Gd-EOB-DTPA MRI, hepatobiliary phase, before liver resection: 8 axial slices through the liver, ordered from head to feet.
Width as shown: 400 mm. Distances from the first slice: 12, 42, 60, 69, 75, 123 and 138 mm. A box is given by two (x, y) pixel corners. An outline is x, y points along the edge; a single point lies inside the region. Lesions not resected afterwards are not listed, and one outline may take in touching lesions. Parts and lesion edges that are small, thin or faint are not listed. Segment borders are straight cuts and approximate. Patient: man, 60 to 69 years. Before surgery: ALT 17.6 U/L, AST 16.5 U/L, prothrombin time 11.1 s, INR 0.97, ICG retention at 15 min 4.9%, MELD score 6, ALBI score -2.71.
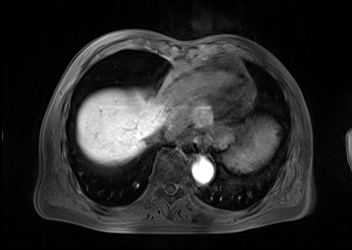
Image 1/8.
Cuts S4, S7 and S8.
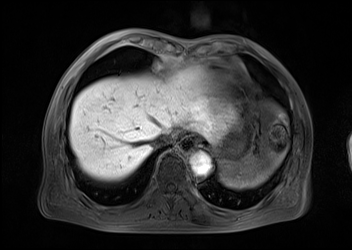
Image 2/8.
Cuts S2, S4, S7 and S8.
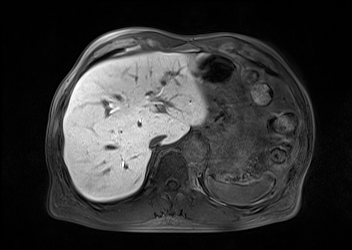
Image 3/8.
Cuts S1, S2, S4, S7 and S8.
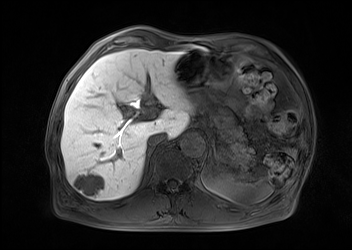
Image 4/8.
Cuts S1, S3, S4, S5 and S6. Liver lesion at (73, 172)-(105, 196), in S6, measuring 38 mm on this slice, hypointense to the surrounding liver.
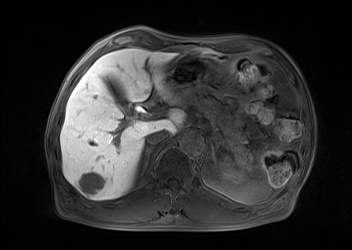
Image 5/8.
Cuts S1, S3, S4, S5 and S6. Liver lesion at (78, 172)-(105, 193), lying in S6, longest diameter 32 mm here, darker than the surrounding parenchyma.
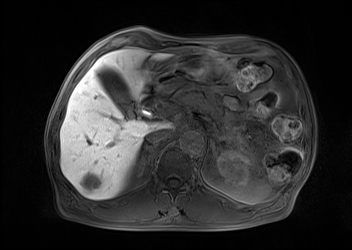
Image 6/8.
Cuts S1, S3, S4, S5 and S6. Liver lesion at (80, 172)-(101, 190), in S6, measuring 25 mm on this slice, darker than the surrounding parenchyma.
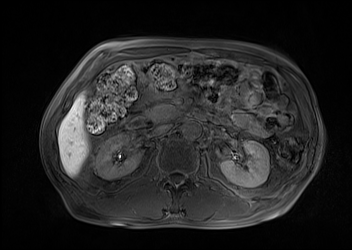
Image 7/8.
Cuts the liver.
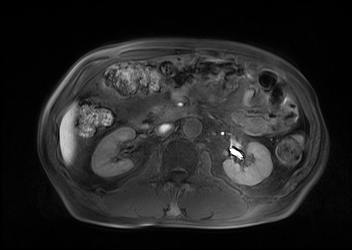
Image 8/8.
Cuts the liver.
Overall: liver lesion in S6, up to 38 mm across; later resected. Histology of the resected specimen: hepatic metastasis.
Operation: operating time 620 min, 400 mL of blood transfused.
No post-hepatectomy liver failure of grade B or C was recorded.